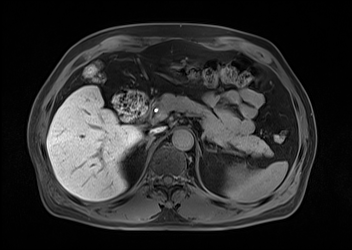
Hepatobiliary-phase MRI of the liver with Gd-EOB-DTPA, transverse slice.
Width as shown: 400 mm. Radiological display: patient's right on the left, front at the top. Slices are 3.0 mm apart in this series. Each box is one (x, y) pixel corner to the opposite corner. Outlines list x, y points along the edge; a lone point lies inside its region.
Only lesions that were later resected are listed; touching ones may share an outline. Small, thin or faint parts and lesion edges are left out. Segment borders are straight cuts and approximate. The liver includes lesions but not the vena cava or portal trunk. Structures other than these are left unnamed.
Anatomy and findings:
- Liver: outline 88,85 94,85 98,88 103,102 103,107 112,113 120,125 131,125 138,129 141,135 141,138 138,141 132,143 131,147 123,154 118,162 118,172 126,183 126,188 115,196 98,201 86,200 72,194 56,179 46,147 46,137 58,109 68,97 80,88
- Spleen: outline 274,163 285,163 285,170 280,181 272,190 264,192 255,199 246,200 233,196 230,170 235,168 243,179 244,176 247,178 250,175 257,174
No resected lesion lies on this slice.